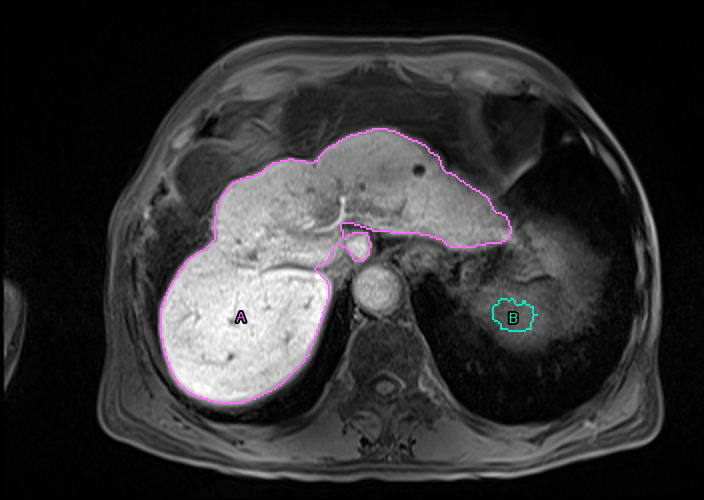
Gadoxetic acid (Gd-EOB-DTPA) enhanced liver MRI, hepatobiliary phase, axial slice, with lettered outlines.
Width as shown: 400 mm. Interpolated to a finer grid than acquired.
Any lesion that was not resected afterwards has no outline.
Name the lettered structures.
A: liver
B: spleen